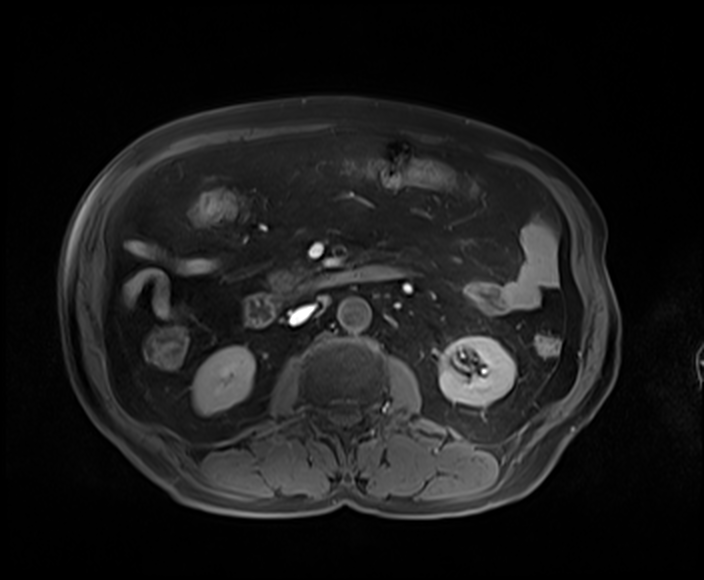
Preoperative liver MRI, hepatobiliary phase (gadoxetate), axial slice.
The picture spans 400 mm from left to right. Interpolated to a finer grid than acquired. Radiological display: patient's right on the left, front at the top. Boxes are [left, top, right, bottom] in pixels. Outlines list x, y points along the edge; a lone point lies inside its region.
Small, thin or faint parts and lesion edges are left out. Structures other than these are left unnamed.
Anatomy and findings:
- Right paraspinal muscle group (erector spinae): [204, 440, 339, 497]
- Left paraspinal muscle group (erector spinae): [360, 434, 499, 499]